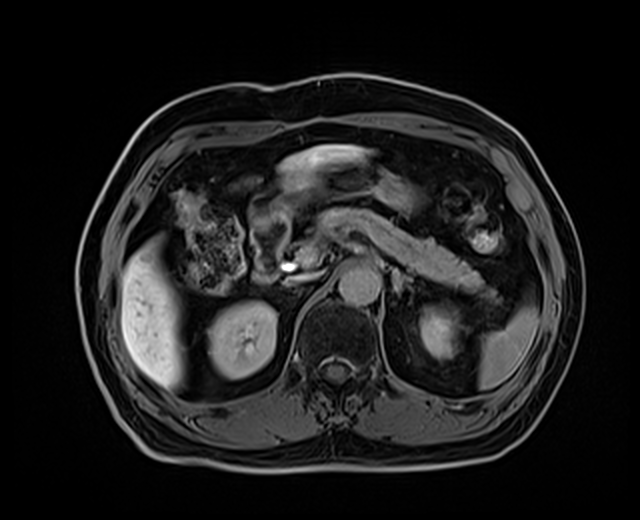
Gadoxetic acid (Gd-EOB-DTPA) enhanced liver MRI, hepatobiliary phase, transverse slice.
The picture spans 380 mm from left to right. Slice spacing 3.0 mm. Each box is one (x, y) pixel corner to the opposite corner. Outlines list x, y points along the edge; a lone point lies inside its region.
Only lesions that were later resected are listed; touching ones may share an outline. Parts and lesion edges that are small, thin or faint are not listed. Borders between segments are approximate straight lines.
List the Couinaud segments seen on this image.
Segments III, V and VI.
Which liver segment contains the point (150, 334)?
Segment VI (right posterior section, inferior).
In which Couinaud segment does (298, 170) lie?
Segment III (left lateral section, inferior).
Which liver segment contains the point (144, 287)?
Segment V (right anterior section, inferior).
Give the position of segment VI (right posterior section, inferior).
Outline 160,306 173,306 175,310 175,343 181,373 173,385 158,383 134,361 122,331 122,312.
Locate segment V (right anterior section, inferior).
Outline 150,242 155,244 155,265 171,294 171,305 122,311 126,268.